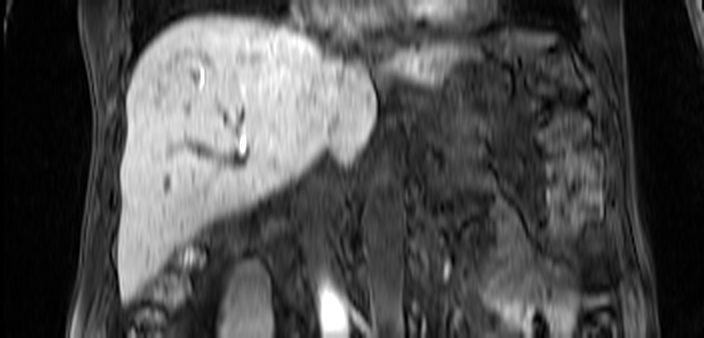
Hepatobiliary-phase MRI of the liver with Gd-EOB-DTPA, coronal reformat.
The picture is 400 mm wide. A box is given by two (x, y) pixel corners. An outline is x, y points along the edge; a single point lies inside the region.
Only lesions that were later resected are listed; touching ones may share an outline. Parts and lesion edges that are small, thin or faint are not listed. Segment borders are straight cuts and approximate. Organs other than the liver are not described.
Couinaud segment I lies at outline (351, 63) (367, 70) (377, 101) (367, 146) (350, 168) (341, 168) (334, 154) (325, 152) (304, 173) (298, 173) (296, 149) (286, 138) (306, 130) (308, 117) (316, 109) (316, 96) (330, 83) (330, 69) (348, 69). Couinaud segment II lies at outline (424, 48) (457, 48) (459, 53) (472, 53) (473, 56) (457, 57) (435, 83) (414, 83) (414, 75) (405, 73) (402, 68) (386, 72) (386, 64) (392, 61) (395, 53) (422, 53). Couinaud segment V: outline (126, 132) (291, 132) (285, 141) (295, 149) (293, 162) (299, 167) (292, 179) (277, 184) (262, 200) (195, 226) (195, 236) (171, 247) (159, 267) (123, 305) (118, 233). Couinaud segment VIII occupies outline (194, 11) (237, 11) (239, 16) (256, 16) (272, 26) (292, 26) (295, 35) (303, 38) (307, 56) (329, 64) (329, 83) (315, 96) (315, 109) (307, 117) (304, 131) (126, 131) (126, 96) (134, 64) (165, 26) (192, 16).
No lesion that was later resected is cut by this slice.